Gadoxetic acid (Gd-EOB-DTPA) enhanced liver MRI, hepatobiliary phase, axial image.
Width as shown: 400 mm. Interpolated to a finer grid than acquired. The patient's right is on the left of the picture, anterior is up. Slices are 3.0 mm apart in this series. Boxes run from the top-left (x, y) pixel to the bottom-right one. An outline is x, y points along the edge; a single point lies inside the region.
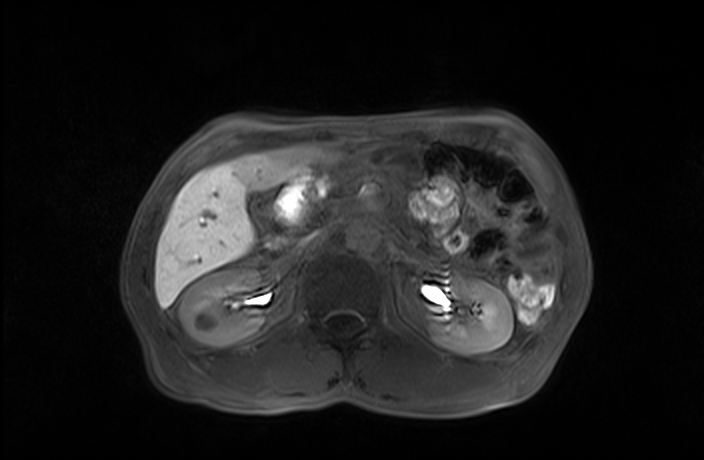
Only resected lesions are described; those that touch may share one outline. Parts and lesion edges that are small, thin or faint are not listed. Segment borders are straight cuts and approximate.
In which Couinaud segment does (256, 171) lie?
Segment IV.
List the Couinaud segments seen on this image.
Segments IV, V and VI.
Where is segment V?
Outline 222,162 229,166 245,194 245,211 253,226 253,247 249,251 162,233 170,206 184,184 204,168.
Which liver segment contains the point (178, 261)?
Segment VI.
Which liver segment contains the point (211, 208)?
Segment V.